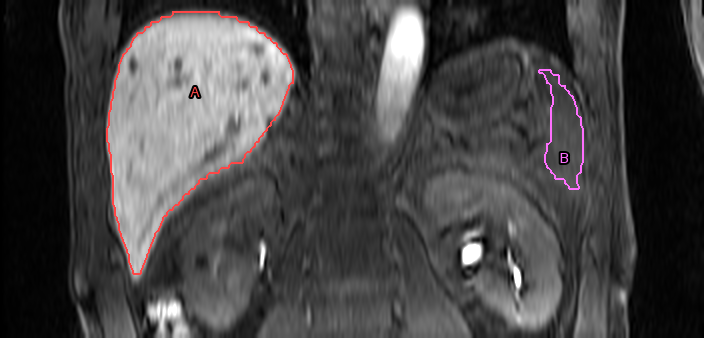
Gadoxetic acid (Gd-EOB-DTPA) enhanced liver MRI, hepatobiliary phase, coronal reformatted image, with lettered outlines.
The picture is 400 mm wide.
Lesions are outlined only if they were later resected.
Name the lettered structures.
A: liver
B: spleen